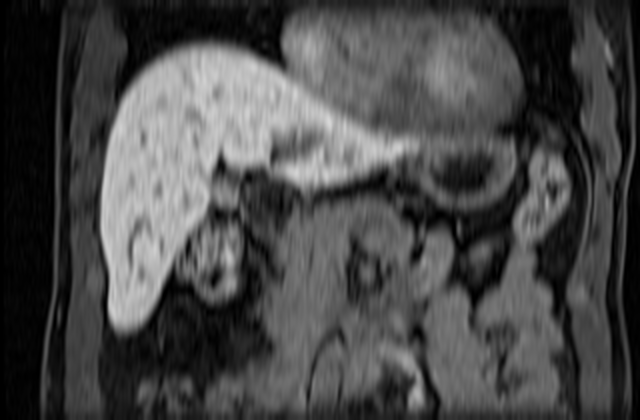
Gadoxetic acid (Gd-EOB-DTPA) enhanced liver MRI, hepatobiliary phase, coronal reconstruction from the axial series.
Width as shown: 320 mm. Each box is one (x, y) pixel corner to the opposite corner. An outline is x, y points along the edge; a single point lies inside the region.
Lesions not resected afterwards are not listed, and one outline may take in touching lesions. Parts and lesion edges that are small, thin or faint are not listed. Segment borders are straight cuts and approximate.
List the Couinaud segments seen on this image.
S2, S3, S4, S5 and S8.
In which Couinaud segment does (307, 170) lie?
S3.
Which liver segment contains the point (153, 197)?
S5.